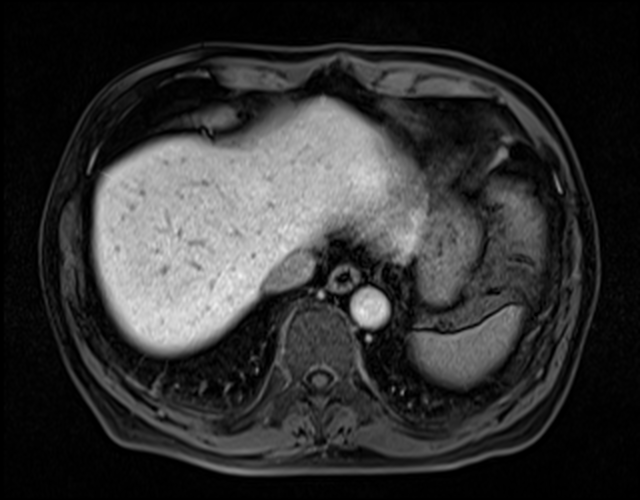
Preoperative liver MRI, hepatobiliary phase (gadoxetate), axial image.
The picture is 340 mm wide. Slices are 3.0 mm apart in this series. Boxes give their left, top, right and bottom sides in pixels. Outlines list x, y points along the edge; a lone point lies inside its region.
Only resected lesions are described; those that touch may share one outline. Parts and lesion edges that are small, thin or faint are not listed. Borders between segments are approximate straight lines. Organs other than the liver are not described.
Segment II is seen at (345, 174). Segment IV lies at (249, 188). Segment VII is seen at (167, 310). Segment VIII lies at (141, 226).